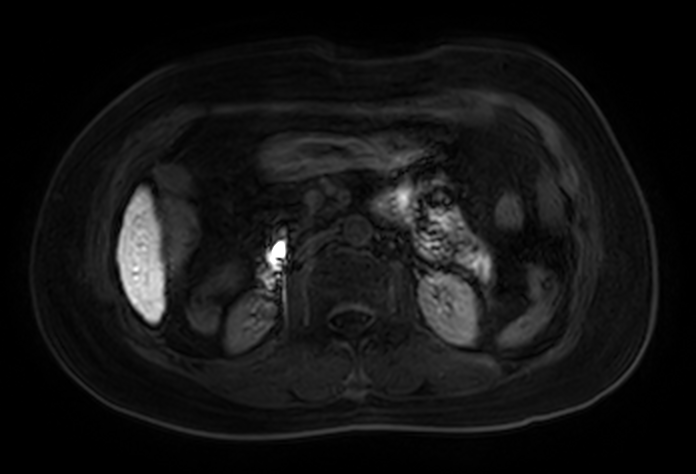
Preoperative liver MRI, hepatobiliary phase (gadoxetate), axial slice.
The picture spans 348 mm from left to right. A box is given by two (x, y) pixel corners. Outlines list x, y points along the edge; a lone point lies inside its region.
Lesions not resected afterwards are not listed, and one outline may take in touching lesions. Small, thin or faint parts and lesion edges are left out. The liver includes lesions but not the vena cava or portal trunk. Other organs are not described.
The liver is seen at outline (140, 186) (145, 186) (149, 196) (159, 234) (157, 259) (163, 276) (163, 307) (157, 319) (148, 319) (132, 303) (118, 259) (126, 212). The spleen lies at outline (542, 172) (553, 180) (561, 194) (561, 219) (557, 223) (548, 223) (542, 217) (540, 190) (538, 189) (538, 176). The right paraspinal musculature is seen at outline (308, 340) (318, 348) (343, 346) (349, 352) (347, 379) (325, 401) (302, 401) (295, 389) (289, 390) (295, 401) (244, 399) (232, 395) (206, 375) (206, 368) (229, 366) (272, 346) (285, 348). Left paraspinal musculature: outline (418, 334) (454, 354) (487, 356) (495, 362) (495, 377) (479, 393) (463, 397) (442, 397) (427, 381) (403, 393) (386, 393) (370, 377) (366, 348) (378, 340) (405, 348).
No lesion that was later resected is cut by this slice.